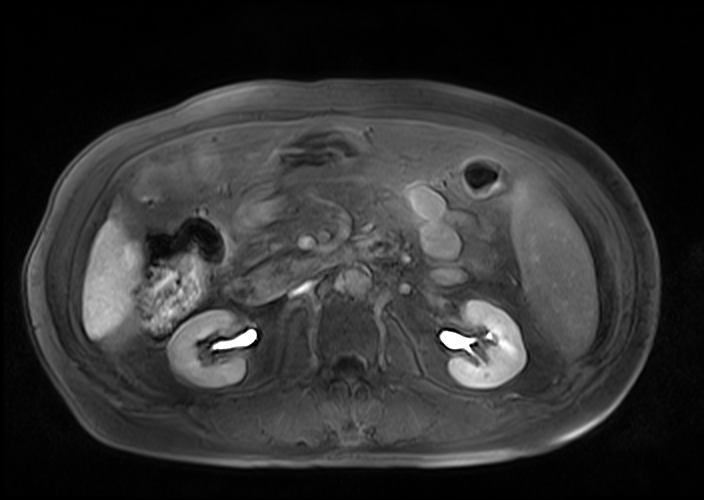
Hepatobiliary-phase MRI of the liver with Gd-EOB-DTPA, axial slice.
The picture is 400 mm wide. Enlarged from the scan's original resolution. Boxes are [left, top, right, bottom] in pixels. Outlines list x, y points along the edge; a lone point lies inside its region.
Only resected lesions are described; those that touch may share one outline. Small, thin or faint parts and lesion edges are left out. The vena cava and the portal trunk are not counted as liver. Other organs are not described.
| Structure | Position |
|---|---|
| liver | [82, 216, 139, 339] |
| spleen | [512, 194, 597, 353] |
| right paraspinal muscle group (erector spinae) | [208, 390, 343, 441] |
| left paraspinal muscle group (erector spinae) | (400, 415) |